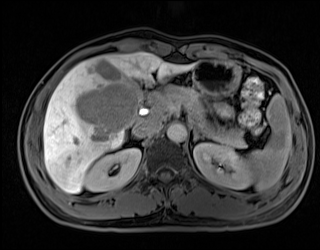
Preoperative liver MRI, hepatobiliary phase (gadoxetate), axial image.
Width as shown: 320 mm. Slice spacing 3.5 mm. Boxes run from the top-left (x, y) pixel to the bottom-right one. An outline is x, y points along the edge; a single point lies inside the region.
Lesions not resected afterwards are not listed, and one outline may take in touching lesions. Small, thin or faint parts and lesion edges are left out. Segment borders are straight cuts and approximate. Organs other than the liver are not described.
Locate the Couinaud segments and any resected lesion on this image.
Segment III (left lateral section, inferior) lies at outline 162,61 163,62 166,62 167,63 170,63 171,64 175,64 176,65 192,65 192,66 189,69 185,71 165,75 162,77 159,77 158,75 158,68. Segment IV (left medial section) is seen at outline 139,52 152,54 161,61 158,67 153,70 148,77 137,77 125,73 108,56. Segment V (right anterior section, inferior) is seen at outline 101,56 107,56 127,76 133,85 138,98 135,120 124,129 123,136 119,139 44,142 45,117 54,91 63,78 77,65. Segment VI (right posterior section, inferior) occupies outline 120,139 122,139 117,146 104,150 88,165 82,178 80,189 77,192 64,190 53,180 48,172 45,163 44,143. The lesion is seen at outline 112,82 122,82 134,91 138,99 136,118 130,125 122,128 113,140 91,141 90,135 94,132 94,125 80,119 76,109 76,98 83,92 95,89 100,83 107,85 and outline 103,58 109,60 110,62 119,70 121,75 120,79 107,80 104,79 99,73 93,73 92,74 87,73 86,69 87,65 95,63 97,60 101,60, in segment V, 68 mm across on this slice (largest piece), hypointense relative to the liver.